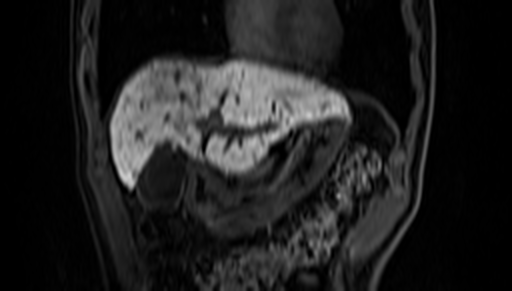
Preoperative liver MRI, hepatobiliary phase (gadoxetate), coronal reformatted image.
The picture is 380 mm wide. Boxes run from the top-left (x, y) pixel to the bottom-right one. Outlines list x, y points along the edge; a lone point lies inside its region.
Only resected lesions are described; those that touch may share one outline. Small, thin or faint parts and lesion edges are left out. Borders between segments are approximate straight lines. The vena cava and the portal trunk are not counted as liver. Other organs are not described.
The liver occupies (110, 57) to (347, 185).
This slice passes through no resected lesion.